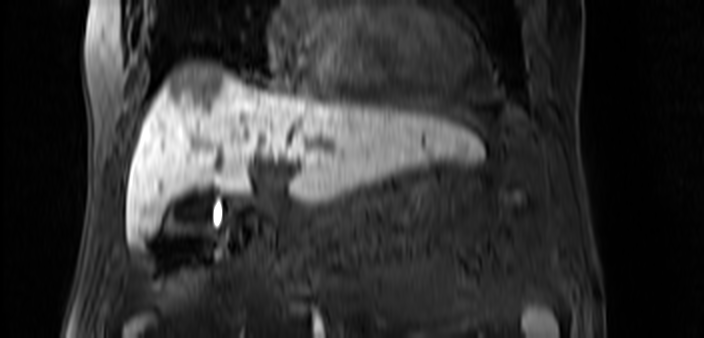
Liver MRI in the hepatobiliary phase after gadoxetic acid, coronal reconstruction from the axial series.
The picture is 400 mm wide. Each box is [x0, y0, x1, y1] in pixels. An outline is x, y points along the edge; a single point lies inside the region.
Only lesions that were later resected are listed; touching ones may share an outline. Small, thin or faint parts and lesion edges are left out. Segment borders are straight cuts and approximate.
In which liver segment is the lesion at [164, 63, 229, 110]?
S8.
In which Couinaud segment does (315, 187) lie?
S3.
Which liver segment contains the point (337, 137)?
S2.
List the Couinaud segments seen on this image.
S2, S3, S4, S5 and S8.
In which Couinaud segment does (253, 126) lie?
S4.